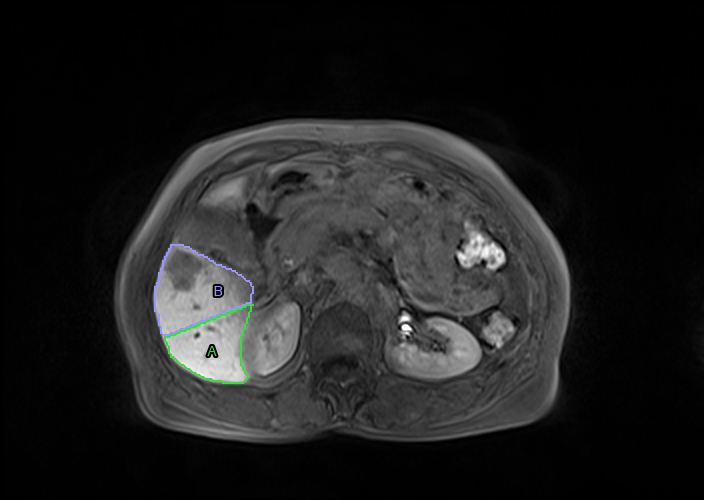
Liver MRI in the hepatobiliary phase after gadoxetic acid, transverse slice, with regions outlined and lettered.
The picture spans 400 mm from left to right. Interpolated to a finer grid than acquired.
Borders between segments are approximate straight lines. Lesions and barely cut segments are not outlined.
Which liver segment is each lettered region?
A: S6
B: S5